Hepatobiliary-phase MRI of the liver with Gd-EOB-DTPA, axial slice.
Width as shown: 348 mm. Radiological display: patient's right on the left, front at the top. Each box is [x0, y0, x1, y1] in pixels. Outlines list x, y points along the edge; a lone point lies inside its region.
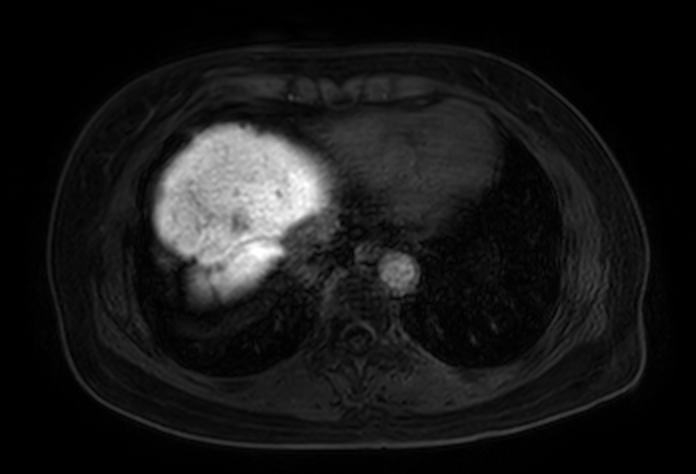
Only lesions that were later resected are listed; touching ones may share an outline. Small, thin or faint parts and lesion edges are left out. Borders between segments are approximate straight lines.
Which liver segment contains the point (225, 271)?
S7.
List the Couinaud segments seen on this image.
S4, S7 and S8.
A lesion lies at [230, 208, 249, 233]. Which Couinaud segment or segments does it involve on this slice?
S8.
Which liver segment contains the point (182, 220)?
S8.